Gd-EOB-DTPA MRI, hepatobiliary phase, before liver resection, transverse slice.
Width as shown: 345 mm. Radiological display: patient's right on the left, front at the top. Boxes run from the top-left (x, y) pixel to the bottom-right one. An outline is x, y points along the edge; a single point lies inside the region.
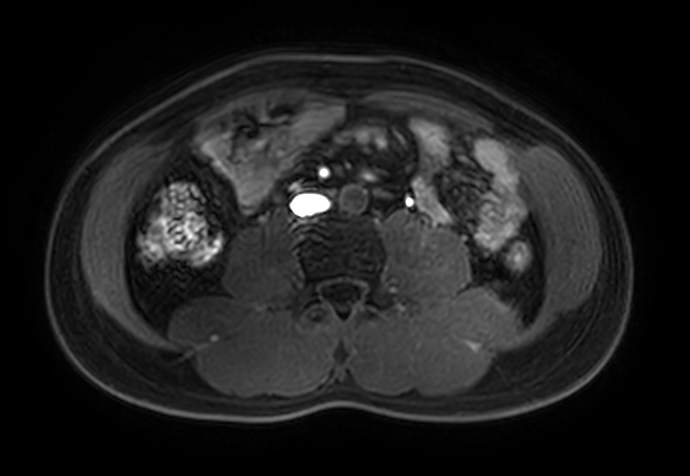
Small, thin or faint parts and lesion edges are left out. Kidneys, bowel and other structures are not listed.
{"right back muscle group (paraspinal)": "(198, 312) to (339, 397)", "left back muscle group (paraspinal)": "(352, 320) to (491, 397)"}